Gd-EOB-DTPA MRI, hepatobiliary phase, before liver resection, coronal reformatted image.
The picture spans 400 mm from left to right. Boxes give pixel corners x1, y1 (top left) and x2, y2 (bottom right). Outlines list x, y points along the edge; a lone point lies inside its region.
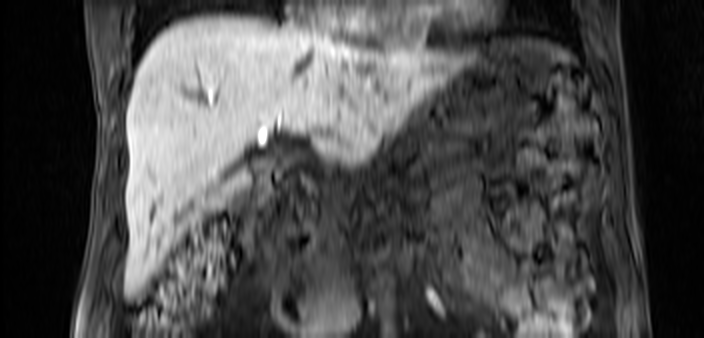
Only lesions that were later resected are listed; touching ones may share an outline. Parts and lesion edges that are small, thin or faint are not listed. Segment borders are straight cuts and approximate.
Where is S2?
Outline 329,42 348,42 363,53 423,48 425,53 481,56 471,57 468,68 459,68 442,89 411,110 402,131 373,131 346,105 331,105 326,98 338,88 332,80 342,77.
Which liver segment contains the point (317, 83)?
S4.
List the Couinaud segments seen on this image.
S1, S2, S4, S5 and S8.
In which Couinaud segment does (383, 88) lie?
S2.
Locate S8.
Outline 200,11 247,11 249,16 259,16 253,25 263,27 279,58 307,59 297,91 295,125 299,131 126,131 136,64 163,26 181,16 198,16.